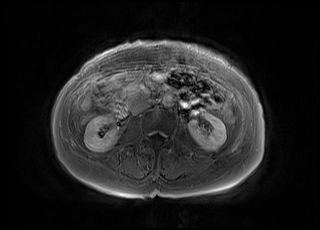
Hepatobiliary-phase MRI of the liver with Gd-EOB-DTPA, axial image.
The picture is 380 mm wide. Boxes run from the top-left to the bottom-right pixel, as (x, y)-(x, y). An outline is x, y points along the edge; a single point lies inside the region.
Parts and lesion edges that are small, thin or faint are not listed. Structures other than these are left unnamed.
{"right paraspinal musculature": "(132, 164)", "left paraspinal musculature": "(173, 169)"}